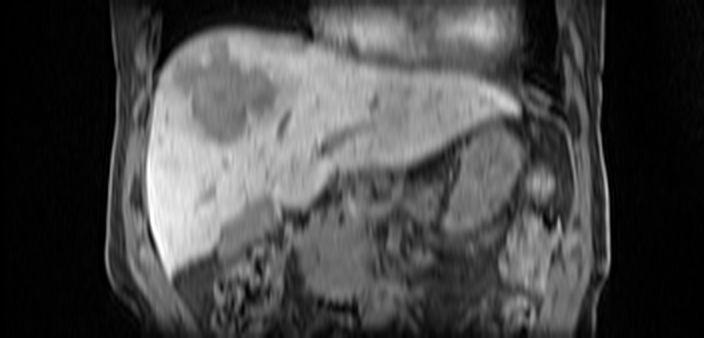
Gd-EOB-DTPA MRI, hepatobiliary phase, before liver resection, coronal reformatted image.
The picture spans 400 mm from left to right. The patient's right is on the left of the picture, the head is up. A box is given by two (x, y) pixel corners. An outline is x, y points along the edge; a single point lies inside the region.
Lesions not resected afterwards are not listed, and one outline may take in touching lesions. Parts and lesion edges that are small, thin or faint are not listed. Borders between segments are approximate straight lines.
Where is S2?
Outline (367, 63) (375, 69) (420, 69) (423, 74) (427, 69) (470, 69) (489, 85) (506, 90) (519, 109) (516, 115) (512, 110) (485, 115) (472, 126) (455, 131) (446, 142) (347, 142) (366, 88).
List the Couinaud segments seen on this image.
S2, S3, S4, S5 and S8.
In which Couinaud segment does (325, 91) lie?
S4.
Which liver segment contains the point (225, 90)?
S8.
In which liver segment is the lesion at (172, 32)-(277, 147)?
S8.
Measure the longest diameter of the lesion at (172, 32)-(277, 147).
About 65 mm.
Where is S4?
Outline (288, 32) (320, 42) (337, 58) (365, 64) (365, 88) (351, 130) (325, 136) (315, 149) (316, 158) (331, 158) (331, 168) (304, 210) (287, 210) (274, 194) (262, 199) (262, 170) (278, 162) (290, 109).